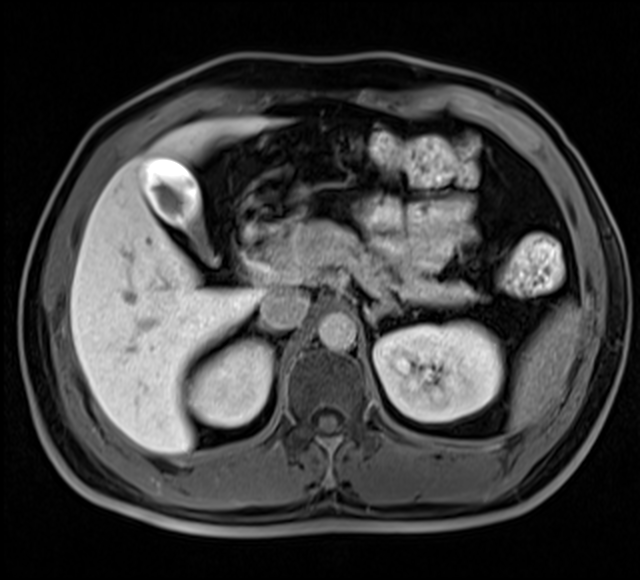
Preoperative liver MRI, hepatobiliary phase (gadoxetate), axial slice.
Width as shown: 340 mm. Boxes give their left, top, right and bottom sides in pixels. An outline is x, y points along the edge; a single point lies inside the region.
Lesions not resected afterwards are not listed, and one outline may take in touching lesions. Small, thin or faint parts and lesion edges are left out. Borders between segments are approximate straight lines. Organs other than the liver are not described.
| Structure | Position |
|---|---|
| segment III (left lateral section, inferior) | left=224, top=118, right=273, bottom=133 |
| segment IV (left medial section) | left=156, top=120, right=227, bottom=155 |
| segment V (right anterior section, inferior) | outline (126, 164) (135, 166) (139, 191) (149, 213) (191, 268) (197, 287) (210, 292) (249, 292) (255, 296) (253, 305) (243, 315) (72, 305) (72, 282) (88, 220) (108, 182) |
| segment VI (right posterior section, inferior) | left=72, top=306, right=241, bottom=451 |